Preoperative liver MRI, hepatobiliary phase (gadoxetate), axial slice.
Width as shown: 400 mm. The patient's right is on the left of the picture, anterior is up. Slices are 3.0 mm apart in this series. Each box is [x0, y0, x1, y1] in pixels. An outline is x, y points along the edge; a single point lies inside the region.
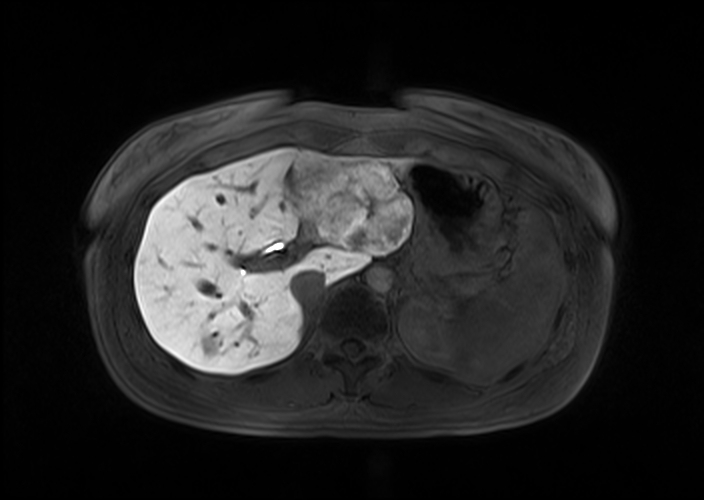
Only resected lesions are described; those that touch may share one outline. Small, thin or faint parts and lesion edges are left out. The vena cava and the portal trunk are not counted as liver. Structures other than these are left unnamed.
{"liver": "[134, 148, 415, 375]", "spleen": "outline 536,216 545,224 545,237 559,268 559,295 555,296 547,337 537,351 505,371 476,375 468,367 458,338 492,302 506,295 528,247 522,224", "liver lesion": "[308, 164, 415, 257]; 61 mm across on this slice"}